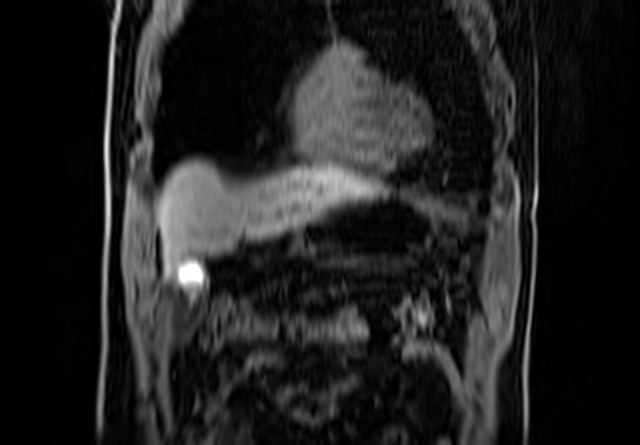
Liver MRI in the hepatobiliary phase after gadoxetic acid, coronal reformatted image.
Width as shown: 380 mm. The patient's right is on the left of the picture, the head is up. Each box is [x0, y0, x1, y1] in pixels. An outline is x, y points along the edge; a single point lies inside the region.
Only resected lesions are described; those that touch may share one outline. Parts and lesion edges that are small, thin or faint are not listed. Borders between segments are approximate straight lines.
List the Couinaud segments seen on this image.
Segments 2, 3 and 4.
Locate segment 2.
Outline 313,162 336,162 339,167 358,172 361,177 374,177 385,190 380,196 369,196 366,201 339,201 336,206 329,206 327,211 262,211 277,172 288,172 291,167 310,167.
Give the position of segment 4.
Outline 183,162 210,162 225,182 252,182 255,177 273,177 273,180 265,205 247,228 247,236 241,237 230,252 189,252 172,267 167,267 158,203 168,178.
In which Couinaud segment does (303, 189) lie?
Segment 2.